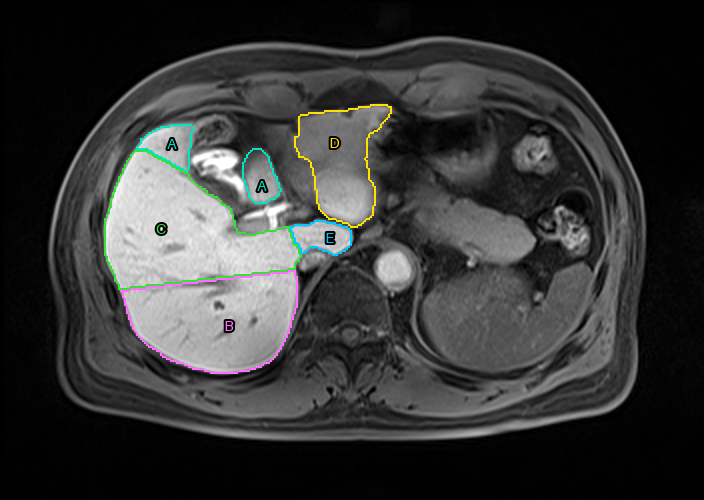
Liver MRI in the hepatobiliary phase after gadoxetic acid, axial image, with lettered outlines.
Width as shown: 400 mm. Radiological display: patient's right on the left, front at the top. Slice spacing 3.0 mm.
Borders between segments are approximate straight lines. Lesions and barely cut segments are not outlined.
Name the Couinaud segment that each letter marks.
A: segment 4
B: segment 6
C: segment 5
D: segment 3
E: segment 1